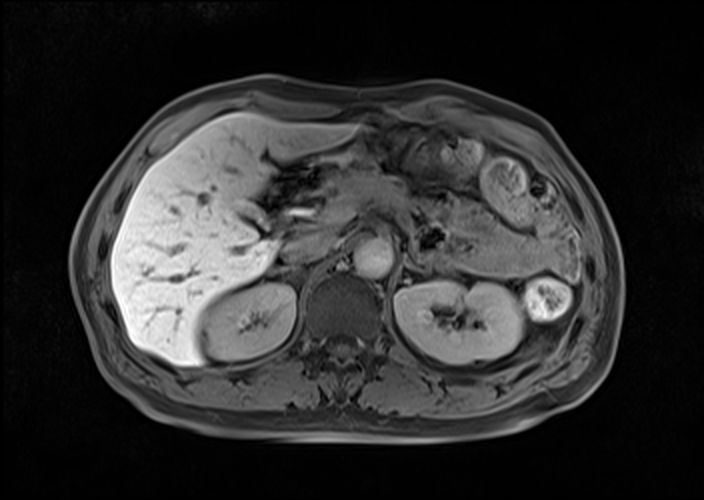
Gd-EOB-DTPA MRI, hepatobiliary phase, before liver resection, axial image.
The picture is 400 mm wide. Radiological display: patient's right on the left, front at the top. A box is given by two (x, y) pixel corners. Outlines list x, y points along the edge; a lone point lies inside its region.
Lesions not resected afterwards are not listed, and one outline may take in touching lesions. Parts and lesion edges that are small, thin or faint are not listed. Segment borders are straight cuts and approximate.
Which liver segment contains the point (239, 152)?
Segment 4.
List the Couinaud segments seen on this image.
Segments 3, 4, 5 and 6.